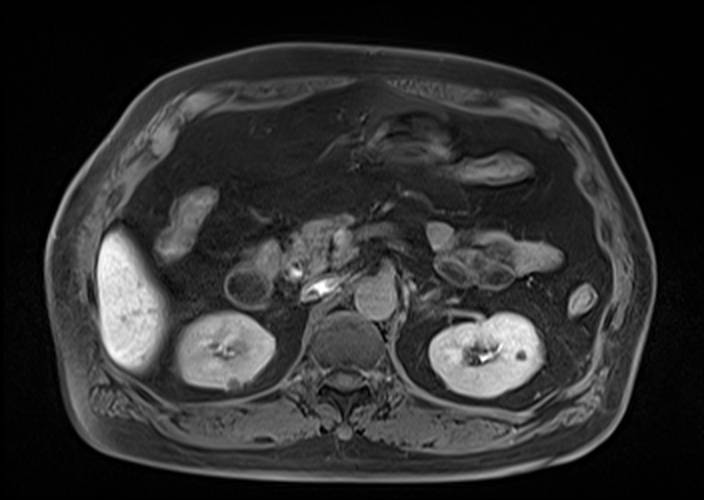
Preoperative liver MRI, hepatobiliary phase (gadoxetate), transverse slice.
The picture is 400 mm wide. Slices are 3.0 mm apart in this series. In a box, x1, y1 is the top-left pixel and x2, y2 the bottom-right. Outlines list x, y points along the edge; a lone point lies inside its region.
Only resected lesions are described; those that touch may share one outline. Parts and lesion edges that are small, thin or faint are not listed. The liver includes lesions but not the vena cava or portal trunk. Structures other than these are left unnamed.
{"liver": "outline 112,226 123,226 129,232 141,252 151,287 161,298 161,337 153,357 143,369 124,369 110,357 100,341 98,258 102,240", "right paraspinal musculature": "outline 278,402 289,402 304,418 313,418 316,406 327,406 339,421 320,427 309,439 276,443 254,435 249,445 230,445 198,439 178,419 202,410 245,416", "left paraspinal musculature": "outline 366,406 373,408 371,419 374,422 385,420 398,406 405,406 426,414 481,418 501,426 503,433 496,433 491,441 467,451 406,451 397,443 364,437 350,418 356,408"}
No lesion that was later resected is cut by this slice.